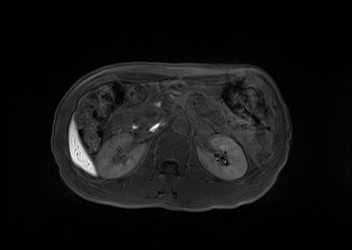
Gd-EOB-DTPA MRI, hepatobiliary phase, before liver resection, axial image.
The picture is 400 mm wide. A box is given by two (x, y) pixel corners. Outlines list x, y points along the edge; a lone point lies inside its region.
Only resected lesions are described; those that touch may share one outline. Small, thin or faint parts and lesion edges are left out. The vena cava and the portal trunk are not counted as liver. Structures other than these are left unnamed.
The liver lies at outline (72, 119) (76, 129) (78, 140) (85, 150) (87, 156) (93, 163) (96, 170) (95, 174) (92, 174) (82, 167) (77, 165) (71, 156) (71, 151) (69, 146) (69, 124). The right paraspinal muscle group (erector spinae) lies at (143, 185). Left paraspinal muscle group (erector spinae): (195, 189).
No resected lesion lies on this slice.